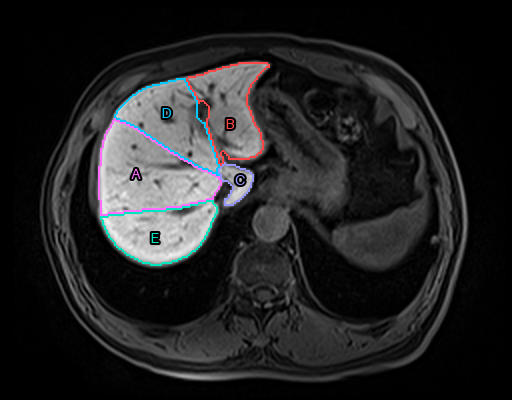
Preoperative liver MRI, hepatobiliary phase (gadoxetate), axial slice, with regions outlined and lettered.
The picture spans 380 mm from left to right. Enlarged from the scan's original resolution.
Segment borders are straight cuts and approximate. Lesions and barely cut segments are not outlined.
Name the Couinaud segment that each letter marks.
A: Couinaud segment VIII
B: Couinaud segment II
C: Couinaud segment I
D: Couinaud segment IV
E: Couinaud segment VII